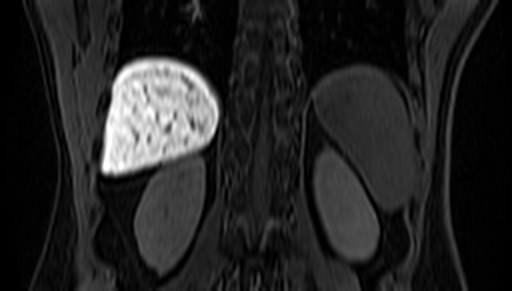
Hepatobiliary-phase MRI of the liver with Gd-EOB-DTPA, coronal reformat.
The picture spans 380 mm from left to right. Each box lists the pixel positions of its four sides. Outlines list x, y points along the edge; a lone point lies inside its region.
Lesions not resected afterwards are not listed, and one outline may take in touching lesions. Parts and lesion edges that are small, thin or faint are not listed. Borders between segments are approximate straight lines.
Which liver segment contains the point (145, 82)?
Segment VII (right posterior section, superior).
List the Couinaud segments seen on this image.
Segments VI and VII.